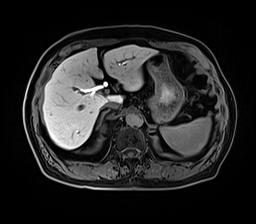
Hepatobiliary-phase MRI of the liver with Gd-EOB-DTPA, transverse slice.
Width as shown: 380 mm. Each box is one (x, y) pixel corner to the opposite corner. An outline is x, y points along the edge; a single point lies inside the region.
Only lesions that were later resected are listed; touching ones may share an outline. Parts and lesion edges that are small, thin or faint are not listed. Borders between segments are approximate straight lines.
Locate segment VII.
(44, 105) to (101, 148).
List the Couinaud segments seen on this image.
Segments I, III, IV, V and VII.
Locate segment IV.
Outline 91,48 96,49 97,66 102,72 102,77 99,78 90,76 92,85 65,60 75,54.
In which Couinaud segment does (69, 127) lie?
Segment VII.
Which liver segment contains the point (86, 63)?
Segment IV.
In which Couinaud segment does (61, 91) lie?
Segment V.